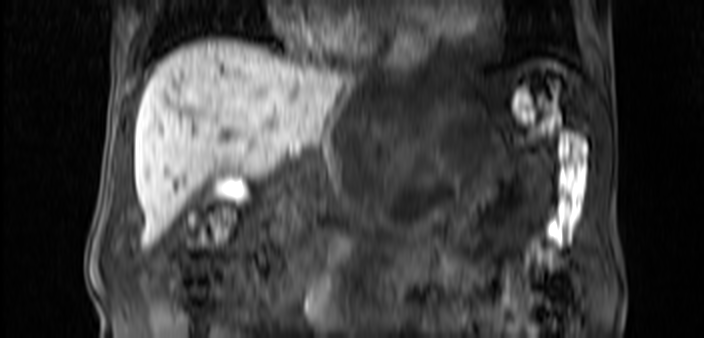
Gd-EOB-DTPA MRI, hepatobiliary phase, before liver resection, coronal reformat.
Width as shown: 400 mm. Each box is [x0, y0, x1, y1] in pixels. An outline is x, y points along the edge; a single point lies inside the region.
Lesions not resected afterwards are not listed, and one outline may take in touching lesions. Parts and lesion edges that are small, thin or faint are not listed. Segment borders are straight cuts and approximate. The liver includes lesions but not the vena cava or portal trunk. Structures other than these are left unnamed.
Liver: outline 195,37 242,37 257,43 257,53 290,58 315,74 456,74 459,85 475,91 471,100 501,117 487,125 503,138 507,162 488,184 475,184 462,200 445,200 434,216 379,226 332,199 320,147 289,147 258,179 206,179 142,252 144,212 132,162 136,107 154,64. Hepatic lesion: outline 357,74 456,74 459,85 475,91 469,100 501,117 485,125 507,151 485,165 478,184 443,200 434,216 393,221 378,210 345,210 332,188 340,170 328,167 324,138 352,98, located in segment II, extending into segment III, measuring 104 mm on this slice, hypointense to the surrounding liver.